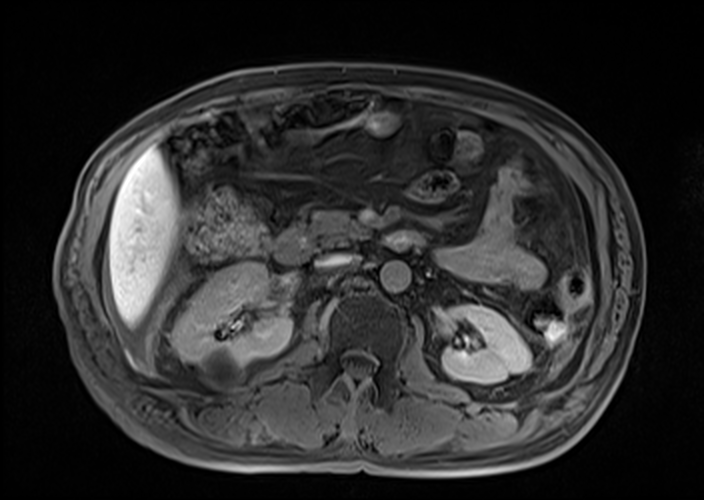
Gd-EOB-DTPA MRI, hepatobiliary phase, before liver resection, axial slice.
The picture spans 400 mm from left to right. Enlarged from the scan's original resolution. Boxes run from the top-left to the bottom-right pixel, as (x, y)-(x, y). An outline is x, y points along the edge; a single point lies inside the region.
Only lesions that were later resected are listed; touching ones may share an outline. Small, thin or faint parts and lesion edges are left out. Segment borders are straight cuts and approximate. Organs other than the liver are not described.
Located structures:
- Segment V (right anterior section, inferior): outline (148, 150) (159, 156) (173, 190) (173, 235) (159, 281) (112, 281) (110, 226) (116, 198) (128, 172)
- Segment VI (right posterior section, inferior): outline (112, 282) (157, 282) (145, 309) (133, 323) (128, 323) (122, 317) (114, 297)
This slice passes through no resected lesion.